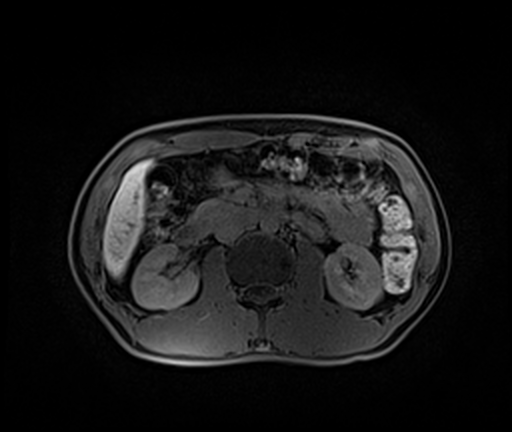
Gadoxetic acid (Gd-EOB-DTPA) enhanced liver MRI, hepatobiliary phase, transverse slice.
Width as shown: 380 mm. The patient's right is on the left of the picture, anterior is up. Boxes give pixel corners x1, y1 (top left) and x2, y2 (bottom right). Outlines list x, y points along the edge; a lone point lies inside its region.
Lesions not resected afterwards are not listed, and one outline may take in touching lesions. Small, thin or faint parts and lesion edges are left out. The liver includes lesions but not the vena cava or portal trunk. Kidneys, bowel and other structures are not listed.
The liver is seen at x1=104 y1=162 x2=149 y2=275. The right paraspinal musculature occupies x1=138 y1=304 x2=257 y2=355. The left paraspinal musculature occupies x1=266 y1=300 x2=381 y2=353.
This slice passes through no resected lesion.